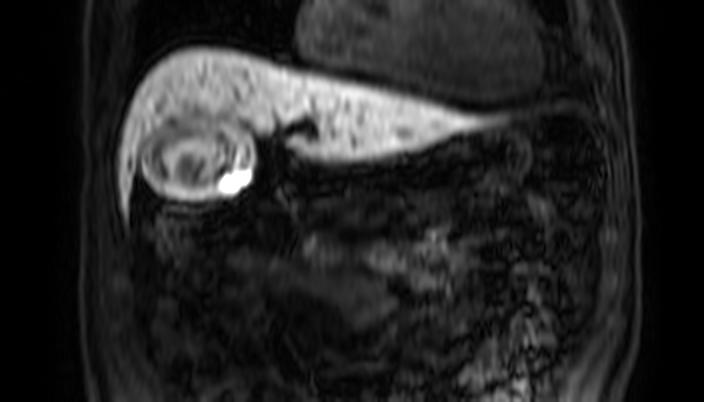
Hepatobiliary-phase MRI of the liver with Gd-EOB-DTPA, coronal reconstruction from the axial series.
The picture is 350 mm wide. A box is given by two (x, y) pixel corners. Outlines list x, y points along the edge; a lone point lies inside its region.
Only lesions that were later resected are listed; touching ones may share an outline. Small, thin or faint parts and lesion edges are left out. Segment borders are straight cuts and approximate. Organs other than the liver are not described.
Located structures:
- S2: outline (317, 76) (326, 76) (328, 80) (340, 80) (342, 84) (370, 84) (384, 96) (402, 96) (405, 101) (427, 101) (429, 105) (445, 105) (447, 109) (455, 109) (461, 117) (487, 117) (487, 123) (317, 124) (308, 115) (314, 103)
- S3: outline (320, 125) (479, 127) (450, 132) (448, 136) (422, 144) (420, 148) (412, 148) (410, 152) (394, 152) (392, 156) (380, 156) (378, 160) (319, 160) (317, 156) (305, 156) (292, 147) (292, 137) (316, 137)
- S4: outline (191, 48) (228, 48) (242, 56) (266, 60) (274, 68) (308, 72) (315, 77) (315, 91) (307, 115) (290, 124) (278, 124) (270, 132) (259, 132) (233, 116) (189, 108) (182, 65) (184, 53)
- S5: outline (127, 132) (139, 133) (139, 139) (135, 145) (135, 171) (129, 172) (127, 174) (127, 227) (123, 228) (122, 227) (122, 133)
- S8: outline (177, 52) (183, 53) (181, 83) (187, 107) (182, 112) (158, 116) (149, 125) (152, 132) (129, 132) (126, 125) (140, 85) (163, 60)
No resected lesion lies on this slice.